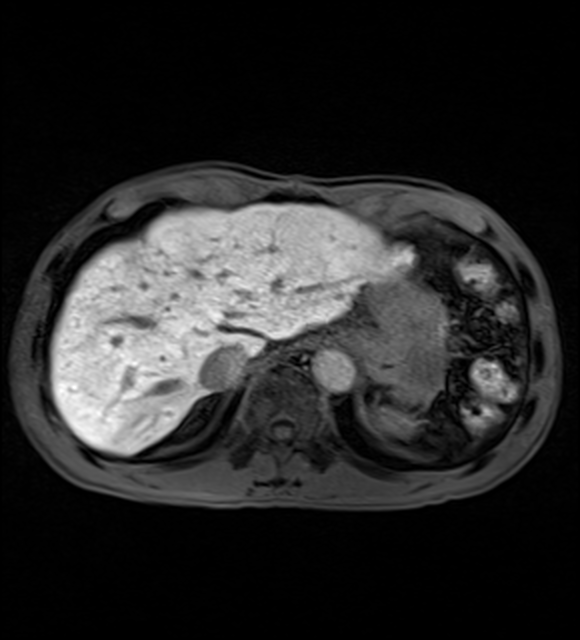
Gd-EOB-DTPA MRI, hepatobiliary phase, before liver resection, transverse slice.
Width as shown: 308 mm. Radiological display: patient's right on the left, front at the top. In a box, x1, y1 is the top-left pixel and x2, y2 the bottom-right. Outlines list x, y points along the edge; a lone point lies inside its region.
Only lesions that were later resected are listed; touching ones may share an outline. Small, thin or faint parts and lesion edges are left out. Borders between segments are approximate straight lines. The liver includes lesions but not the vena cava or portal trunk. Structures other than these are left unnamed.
The liver occupies outline 258,204 337,210 373,230 384,246 409,252 411,259 391,277 362,283 339,315 287,337 264,337 263,347 253,355 237,345 216,347 197,374 205,395 189,406 173,429 139,451 116,453 78,437 56,403 52,344 82,270 110,246 143,240 150,226 168,214 237,212.